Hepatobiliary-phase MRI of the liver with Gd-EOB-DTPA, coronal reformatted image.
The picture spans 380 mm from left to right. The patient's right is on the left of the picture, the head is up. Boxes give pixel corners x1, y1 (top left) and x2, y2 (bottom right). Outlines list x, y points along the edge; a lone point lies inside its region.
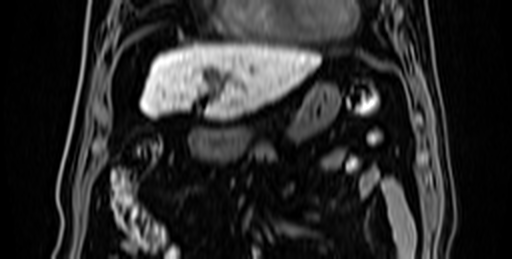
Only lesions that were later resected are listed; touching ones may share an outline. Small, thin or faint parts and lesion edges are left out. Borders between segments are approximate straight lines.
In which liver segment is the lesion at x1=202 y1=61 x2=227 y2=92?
Segment II with extension into segment III.
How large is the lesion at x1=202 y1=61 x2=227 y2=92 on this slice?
About 27 mm.
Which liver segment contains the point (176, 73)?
Segment IV.
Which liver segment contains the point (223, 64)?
Segment II.
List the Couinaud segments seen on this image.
Segments II, III and IV.
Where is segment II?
Outline 207,40 218,40 221,45 307,45 309,49 317,49 323,55 317,67 312,68 298,84 200,84.
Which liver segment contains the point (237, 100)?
Segment III.
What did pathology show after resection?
Intrahepatic cholangiocarcinoma.